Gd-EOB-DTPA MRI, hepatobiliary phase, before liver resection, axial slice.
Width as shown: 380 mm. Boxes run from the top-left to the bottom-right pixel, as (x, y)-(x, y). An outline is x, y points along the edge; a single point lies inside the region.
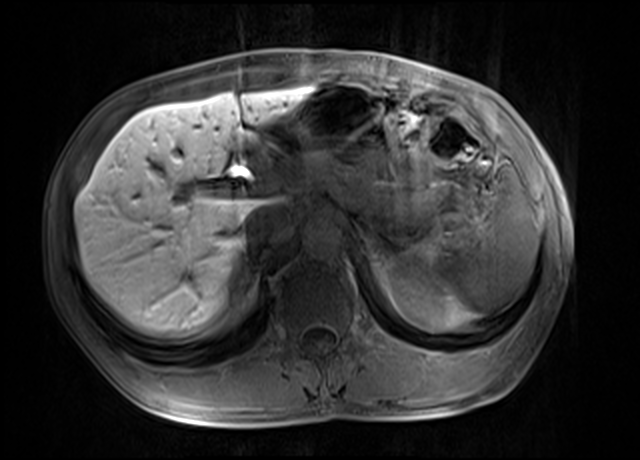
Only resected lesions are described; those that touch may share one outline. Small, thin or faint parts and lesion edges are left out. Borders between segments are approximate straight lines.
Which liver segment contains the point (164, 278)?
Segment 7.
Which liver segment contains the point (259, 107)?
Segment 3.
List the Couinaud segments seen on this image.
Segments 3, 4, 7 and 8.
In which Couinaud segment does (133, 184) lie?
Segment 8.